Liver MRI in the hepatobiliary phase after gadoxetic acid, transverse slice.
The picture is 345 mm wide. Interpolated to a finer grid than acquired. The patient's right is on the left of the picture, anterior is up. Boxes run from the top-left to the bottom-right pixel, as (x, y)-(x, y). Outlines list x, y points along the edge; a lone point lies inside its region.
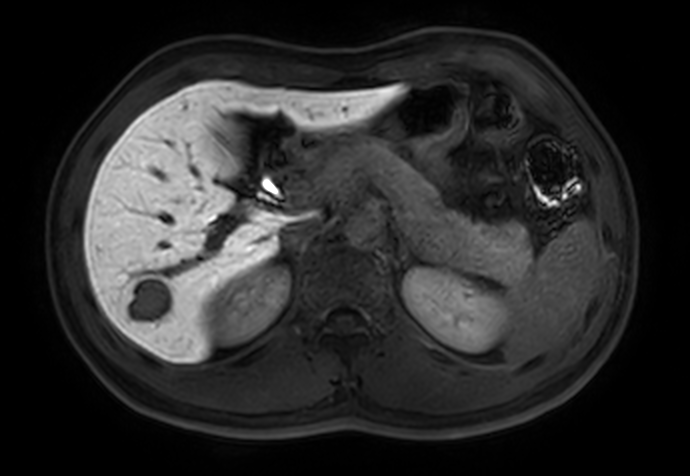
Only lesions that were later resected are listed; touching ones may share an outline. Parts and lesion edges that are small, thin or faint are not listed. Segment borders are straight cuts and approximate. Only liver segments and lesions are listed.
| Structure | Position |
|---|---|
| Couinaud segment III | outline (384, 86) (399, 86) (401, 93) (373, 115) (353, 123) (319, 129) (304, 127) (278, 109) (278, 90) (345, 92) |
| Couinaud segment IV | outline (202, 82) (237, 82) (277, 90) (277, 109) (269, 113) (247, 109) (230, 113) (229, 129) (217, 136) (225, 150) (220, 153) (170, 101) (174, 94) |
| Couinaud segment V | outline (168, 98) (223, 154) (215, 170) (215, 183) (233, 196) (231, 205) (207, 224) (205, 233) (86, 231) (88, 200) (104, 158) (136, 118) and outline (256, 212) (267, 212) (279, 218) (279, 223) (273, 233) (234, 233) (247, 224) (252, 214) |
| Couinaud segment VI | outline (84, 232) (205, 234) (206, 252) (217, 252) (232, 234) (275, 234) (275, 249) (218, 283) (207, 296) (203, 304) (207, 353) (197, 361) (170, 361) (126, 335) (104, 311) (90, 281) |
| liver lesion | (128, 278)-(171, 321); in Couinaud segment VI; longest diameter 25 mm here; hypointense to the surrounding liver |